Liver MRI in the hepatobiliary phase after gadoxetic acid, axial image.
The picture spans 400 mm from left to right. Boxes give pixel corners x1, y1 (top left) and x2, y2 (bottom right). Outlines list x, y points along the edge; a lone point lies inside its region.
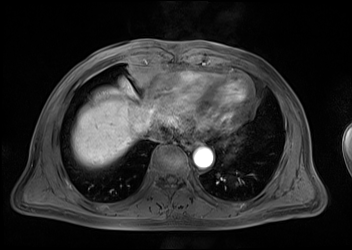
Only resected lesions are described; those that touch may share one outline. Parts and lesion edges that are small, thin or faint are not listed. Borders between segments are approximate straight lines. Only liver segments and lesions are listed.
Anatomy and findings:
- Segment IV: outline 113,98 122,98 136,106 146,109 149,113 149,123 147,127 140,130 97,104 97,103
- Segment VII: outline 125,147 126,147 121,154 111,161 99,166 89,166 79,160 80,159
- Segment VIII: outline 96,104 141,131 127,146 79,159 73,146 73,132 81,112